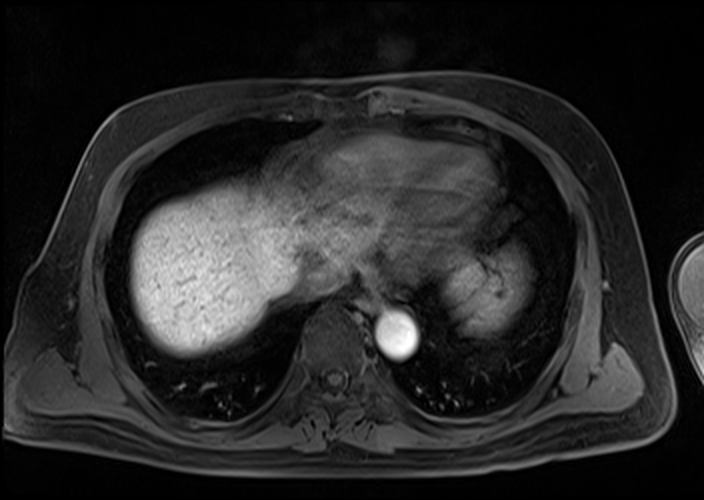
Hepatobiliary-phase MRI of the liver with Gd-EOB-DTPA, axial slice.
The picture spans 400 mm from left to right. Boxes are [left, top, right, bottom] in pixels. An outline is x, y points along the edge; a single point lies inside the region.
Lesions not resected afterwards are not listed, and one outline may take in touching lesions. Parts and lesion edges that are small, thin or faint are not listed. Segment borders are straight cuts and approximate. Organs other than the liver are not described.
{"segment 2": "(460, 285)", "segment 4": "outline 224,190 245,190 250,196 261,196 268,202 277,204 293,224 297,253 198,201 208,194", "segment 7": "outline 262,306 265,309 243,337 221,349 199,355 172,355 158,347 148,333", "segment 8": "outline 196,200 297,254 301,258 301,277 293,291 284,291 266,301 267,305 148,331 132,301 130,268 136,249 136,232 154,208 163,208 170,202"}
No resected lesion lies on this slice.